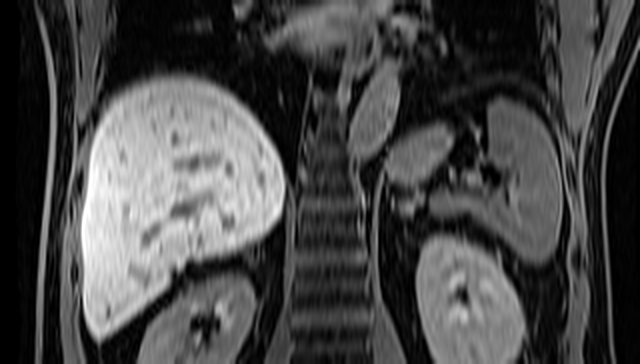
Gadoxetic acid (Gd-EOB-DTPA) enhanced liver MRI, hepatobiliary phase, coronal reformat.
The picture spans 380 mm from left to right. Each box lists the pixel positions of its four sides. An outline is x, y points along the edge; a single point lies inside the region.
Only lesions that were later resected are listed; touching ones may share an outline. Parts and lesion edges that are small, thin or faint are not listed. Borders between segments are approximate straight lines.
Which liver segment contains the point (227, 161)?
Segment VII.
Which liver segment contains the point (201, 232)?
Segment VI.
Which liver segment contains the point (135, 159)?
Segment VIII.
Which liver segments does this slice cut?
Segments V, VI, VII and VIII.